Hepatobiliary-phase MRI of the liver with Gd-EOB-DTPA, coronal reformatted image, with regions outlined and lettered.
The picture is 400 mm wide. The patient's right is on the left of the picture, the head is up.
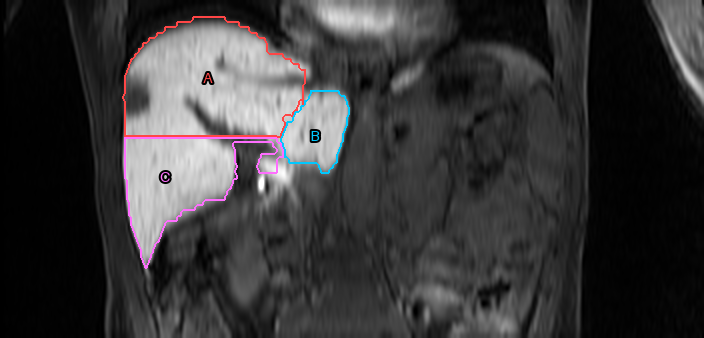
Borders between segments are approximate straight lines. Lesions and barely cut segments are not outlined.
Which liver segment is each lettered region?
A: S8
B: S1
C: S5